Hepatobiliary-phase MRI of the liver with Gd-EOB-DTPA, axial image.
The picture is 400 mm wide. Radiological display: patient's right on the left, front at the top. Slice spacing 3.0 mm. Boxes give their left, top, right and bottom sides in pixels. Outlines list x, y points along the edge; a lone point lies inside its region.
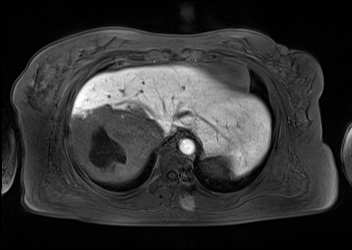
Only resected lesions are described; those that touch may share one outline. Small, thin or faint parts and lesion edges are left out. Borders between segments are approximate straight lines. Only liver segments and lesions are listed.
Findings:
- Segment I: (169, 129)
- Segment II: (238, 127)
- Segment IV: (155, 88)
- Segment VII: (109, 148)
- Segment VIII: (100, 95)
- Liver lesion: left=68, top=105, right=156, bottom=178; lying in segment VII; measuring 102 mm on this slice; darker than the surrounding parenchyma